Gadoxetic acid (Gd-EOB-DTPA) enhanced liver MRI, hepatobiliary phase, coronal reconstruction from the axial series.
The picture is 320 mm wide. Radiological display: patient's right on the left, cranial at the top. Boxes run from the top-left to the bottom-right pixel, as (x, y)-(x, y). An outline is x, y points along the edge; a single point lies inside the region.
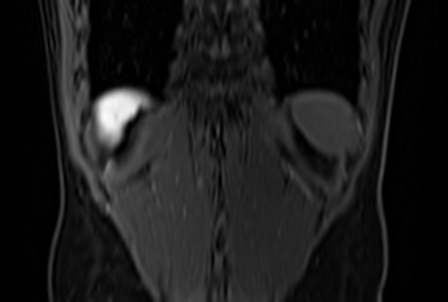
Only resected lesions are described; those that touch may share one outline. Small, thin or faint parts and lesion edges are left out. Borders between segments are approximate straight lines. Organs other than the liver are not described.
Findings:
- S6: (111, 126)
- S7: (119, 104)